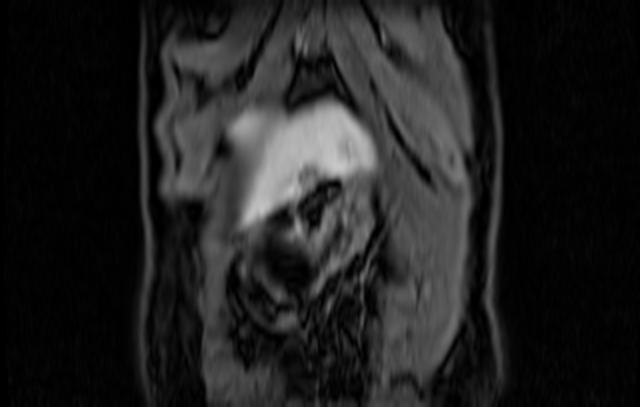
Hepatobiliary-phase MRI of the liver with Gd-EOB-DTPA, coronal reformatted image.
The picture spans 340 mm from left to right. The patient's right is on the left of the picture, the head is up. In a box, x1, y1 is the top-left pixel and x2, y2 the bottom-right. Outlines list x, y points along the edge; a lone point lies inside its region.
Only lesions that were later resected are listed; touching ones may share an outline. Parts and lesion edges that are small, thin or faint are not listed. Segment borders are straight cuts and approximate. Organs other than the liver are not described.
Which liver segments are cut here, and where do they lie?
Segment II occupies outline 323,102 334,102 337,107 344,107 347,114 347,117 346,118 307,118 306,117 306,114 310,113 312,111 313,107 320,107. Segment III: outline 305,118 354,119 371,142 369,162 363,163 360,169 349,169 346,174 327,174 314,186 305,186 302,180 296,179 294,168 296,119. Segment IV is seen at outline 243,113 268,113 271,119 275,113 284,113 287,119 295,119 295,179 311,187 305,191 300,186 296,197 273,202 251,219 246,219 244,210 252,159 230,134. The liver lesion occupies outline 315,158 321,165 321,173 325,176 325,179 317,180 315,185 311,187 310,191 305,191 304,187 300,185 298,171 301,164 312,164, longest diameter 18 mm here, hypointense relative to the liver.